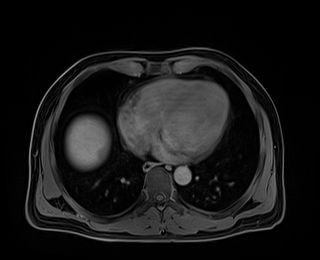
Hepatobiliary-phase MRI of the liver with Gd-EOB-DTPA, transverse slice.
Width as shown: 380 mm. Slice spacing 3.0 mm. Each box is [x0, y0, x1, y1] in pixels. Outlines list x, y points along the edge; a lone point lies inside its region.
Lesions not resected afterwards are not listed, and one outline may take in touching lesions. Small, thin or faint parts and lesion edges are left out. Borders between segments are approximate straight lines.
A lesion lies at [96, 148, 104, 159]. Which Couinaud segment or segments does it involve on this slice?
Segment VIII.
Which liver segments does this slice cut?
Segment VIII.
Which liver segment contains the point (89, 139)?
Segment VIII (right anterior section, superior).